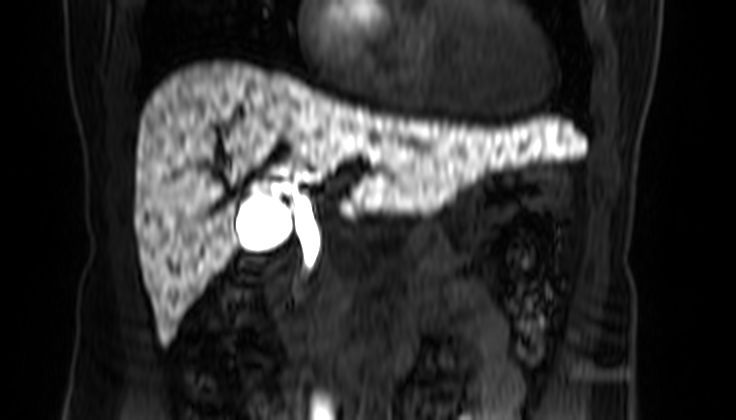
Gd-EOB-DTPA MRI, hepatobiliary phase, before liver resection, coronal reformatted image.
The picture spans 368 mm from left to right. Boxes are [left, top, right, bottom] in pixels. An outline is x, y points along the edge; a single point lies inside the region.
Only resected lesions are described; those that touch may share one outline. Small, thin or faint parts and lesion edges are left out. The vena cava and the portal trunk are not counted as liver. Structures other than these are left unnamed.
The liver lies at outline 197,60 256,64 391,120 459,128 570,120 587,146 580,159 479,171 472,187 451,193 456,203 424,215 366,203 345,211 342,201 370,170 366,159 235,187 235,250 224,271 203,281 165,347 140,274 138,125 154,89.
No lesion that was later resected is cut by this slice.